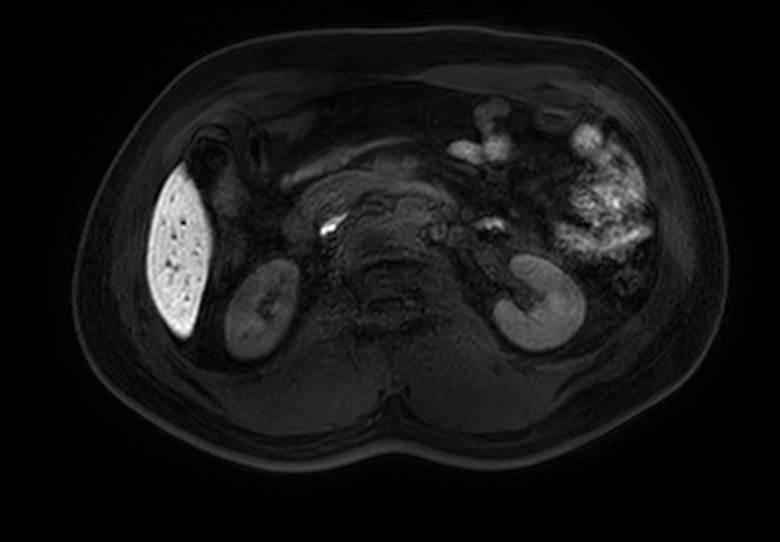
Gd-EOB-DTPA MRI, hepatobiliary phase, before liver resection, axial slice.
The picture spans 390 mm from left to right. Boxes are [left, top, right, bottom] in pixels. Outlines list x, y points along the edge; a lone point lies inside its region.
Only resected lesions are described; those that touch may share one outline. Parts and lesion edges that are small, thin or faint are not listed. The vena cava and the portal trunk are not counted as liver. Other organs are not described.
{"liver": "[148, 170, 209, 339]", "right paraspinal musculature": "[222, 342, 389, 435]", "left paraspinal musculature": "[400, 330, 557, 429]"}
This slice passes through no resected lesion.